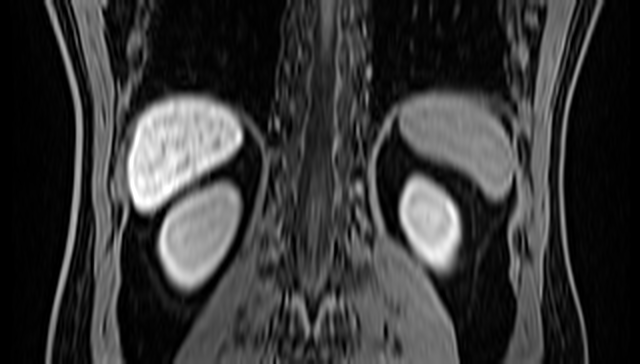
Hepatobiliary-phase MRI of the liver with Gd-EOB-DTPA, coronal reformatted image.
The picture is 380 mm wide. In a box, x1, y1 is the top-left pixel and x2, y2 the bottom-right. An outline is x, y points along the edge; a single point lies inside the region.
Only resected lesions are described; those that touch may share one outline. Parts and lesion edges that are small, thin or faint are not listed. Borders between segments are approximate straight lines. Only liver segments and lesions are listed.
{"S6": "x1=128 y1=161 x2=217 y2=211", "S7": "x1=130 y1=96 x2=241 y2=161"}
No resected lesion lies on this slice.